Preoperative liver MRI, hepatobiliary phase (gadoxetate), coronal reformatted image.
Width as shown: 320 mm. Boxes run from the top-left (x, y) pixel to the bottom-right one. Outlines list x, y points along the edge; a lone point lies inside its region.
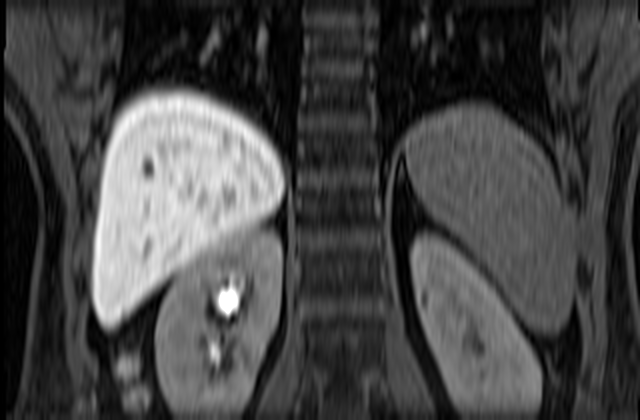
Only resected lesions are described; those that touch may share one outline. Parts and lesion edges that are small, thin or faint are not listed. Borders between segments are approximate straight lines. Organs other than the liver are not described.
Segment VI lies at outline 100,210 269,210 269,215 261,216 252,230 237,230 234,237 223,237 208,251 199,251 186,265 177,265 128,314 105,328 94,306. Segment VII is seen at (100, 91) to (283, 209).
This slice passes through no resected lesion.